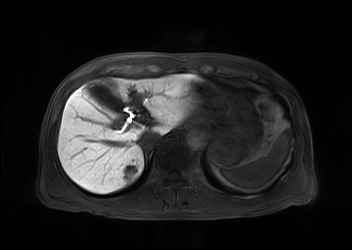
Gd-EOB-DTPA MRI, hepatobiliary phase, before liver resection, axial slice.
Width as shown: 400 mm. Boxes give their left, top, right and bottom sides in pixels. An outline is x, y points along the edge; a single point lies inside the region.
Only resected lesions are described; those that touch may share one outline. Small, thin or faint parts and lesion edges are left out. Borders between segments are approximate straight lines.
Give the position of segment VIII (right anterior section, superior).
Outline (81, 87) (114, 117) (132, 129) (139, 130) (140, 133) (138, 135) (137, 141) (58, 145) (60, 124) (64, 108) (71, 95).
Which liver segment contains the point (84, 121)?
Segment VIII (right anterior section, superior).
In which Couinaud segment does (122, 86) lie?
Segment IV (left medial section).
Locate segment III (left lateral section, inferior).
Outline (172, 74) (194, 74) (201, 78) (201, 81) (193, 82) (190, 85) (191, 91) (196, 101) (196, 107) (178, 127) (172, 127) (156, 120) (145, 106) (145, 99) (140, 93) (140, 80) (156, 79).
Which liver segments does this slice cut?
Segments I, III, IV, VII and VIII.
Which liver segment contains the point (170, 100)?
Segment III (left lateral section, inferior).